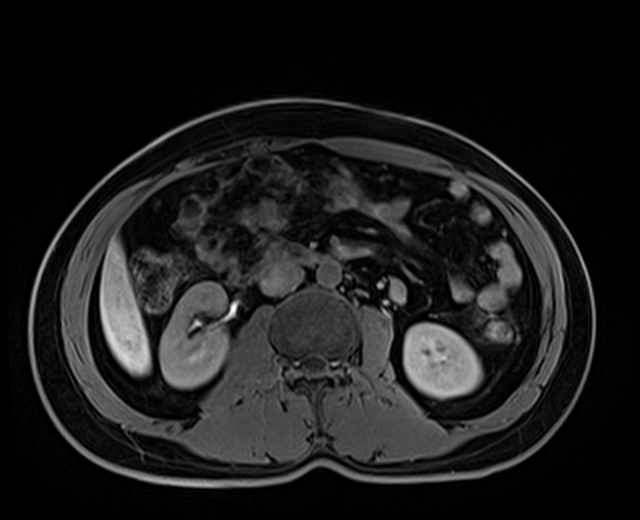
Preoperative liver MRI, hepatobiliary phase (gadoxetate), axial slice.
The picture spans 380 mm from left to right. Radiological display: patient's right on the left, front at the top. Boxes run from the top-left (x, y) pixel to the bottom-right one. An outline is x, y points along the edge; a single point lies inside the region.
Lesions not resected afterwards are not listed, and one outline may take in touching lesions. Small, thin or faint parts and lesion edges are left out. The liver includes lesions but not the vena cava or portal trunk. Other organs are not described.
{"liver": "outline 112,242 117,242 121,250 127,283 147,340 149,365 141,373 130,371 118,359 102,321 100,282", "right paraspinal musculature": "outline 274,394 288,400 301,400 309,412 309,435 305,438 309,449 301,457 276,459 268,455 267,461 238,461 206,455 186,441 188,432 223,410 226,404 241,404 246,398 267,398", "left paraspinal musculature": "outline 350,390 371,392 398,410 437,424 447,432 451,445 441,453 387,461 376,461 380,455 377,449 367,459 340,453 334,447 336,438 324,425 324,404 330,394 345,394"}
No resected lesion lies on this slice.